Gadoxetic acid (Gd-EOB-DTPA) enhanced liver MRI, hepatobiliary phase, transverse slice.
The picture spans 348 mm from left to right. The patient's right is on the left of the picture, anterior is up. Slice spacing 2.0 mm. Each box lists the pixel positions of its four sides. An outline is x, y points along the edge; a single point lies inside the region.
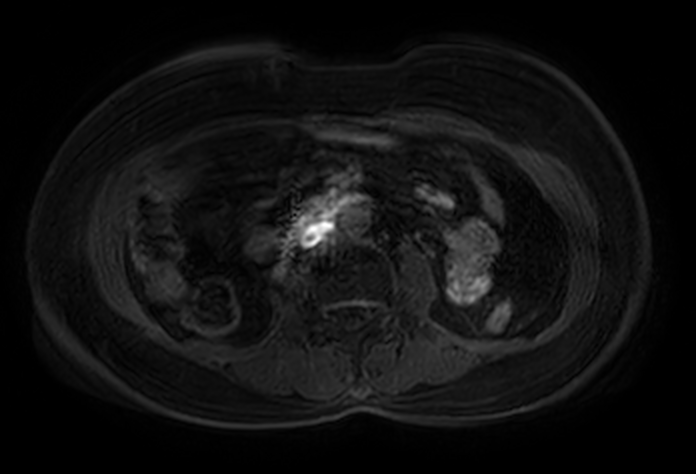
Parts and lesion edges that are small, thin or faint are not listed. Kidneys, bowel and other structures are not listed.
The right paraspinal muscle group (erector spinae) lies at outline (280, 340) (295, 340) (304, 354) (310, 346) (327, 346) (334, 356) (339, 350) (343, 354) (341, 391) (331, 399) (306, 399) (293, 385) (291, 391) (258, 391) (238, 379) (234, 366) (251, 362) (272, 342). The left paraspinal muscle group (erector spinae) occupies outline (414, 332) (430, 342) (441, 336) (454, 350) (459, 346) (469, 356) (461, 375) (447, 383) (414, 383) (403, 391) (384, 391) (370, 383) (362, 373) (368, 352) (376, 344) (395, 344) (399, 358).